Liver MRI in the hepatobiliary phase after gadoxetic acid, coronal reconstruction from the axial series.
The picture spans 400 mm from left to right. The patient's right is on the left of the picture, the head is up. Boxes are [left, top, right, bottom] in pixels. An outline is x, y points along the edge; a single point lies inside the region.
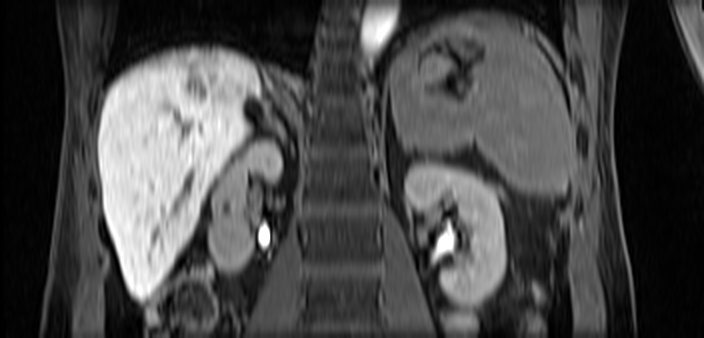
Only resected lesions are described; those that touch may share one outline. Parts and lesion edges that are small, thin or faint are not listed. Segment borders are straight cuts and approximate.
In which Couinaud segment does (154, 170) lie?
S6.
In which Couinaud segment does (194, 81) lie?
S7.
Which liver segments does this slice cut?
S6 and S7.